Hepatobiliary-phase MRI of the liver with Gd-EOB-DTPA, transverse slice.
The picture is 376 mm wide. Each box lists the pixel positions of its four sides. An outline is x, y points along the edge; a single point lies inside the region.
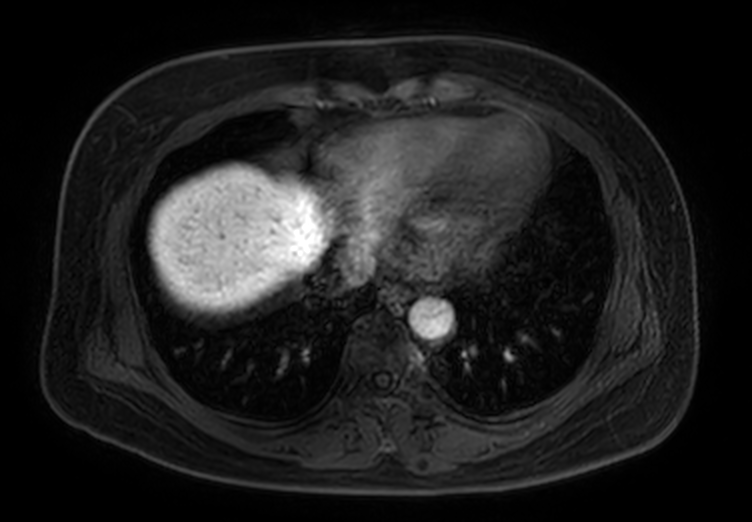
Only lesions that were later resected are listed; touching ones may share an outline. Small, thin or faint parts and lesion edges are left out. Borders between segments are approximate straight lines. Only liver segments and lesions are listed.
Findings:
- Segment IV: outline (234, 166) (247, 166) (274, 180) (293, 180) (303, 186) (313, 196) (321, 220) (321, 247) (312, 247) (294, 231) (240, 177)
- Segment VII: outline (204, 278) (281, 278) (281, 281) (243, 305) (223, 309) (188, 305) (180, 301) (166, 283) (166, 280)
- Segment VIII: outline (228, 166) (233, 166) (239, 177) (317, 250) (315, 257) (283, 279) (164, 279) (150, 243) (158, 206) (188, 180)
This slice passes through no resected lesion.